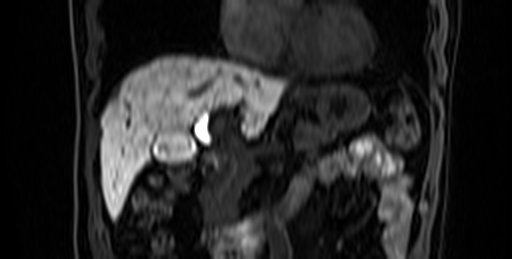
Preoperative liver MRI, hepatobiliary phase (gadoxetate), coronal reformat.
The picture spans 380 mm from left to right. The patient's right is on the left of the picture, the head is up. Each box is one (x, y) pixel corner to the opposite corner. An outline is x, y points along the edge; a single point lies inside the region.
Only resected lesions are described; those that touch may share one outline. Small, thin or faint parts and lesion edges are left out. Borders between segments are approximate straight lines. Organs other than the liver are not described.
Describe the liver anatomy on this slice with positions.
Segment I occupies (240, 113) to (267, 137). Segment II lies at (232, 65) to (285, 105). Segment III: outline 242,105 274,105 275,108 267,117 262,116 260,112 242,112. Segment IV is seen at outline 204,57 209,61 229,61 231,65 235,65 237,91 231,104 219,104 217,108 211,108 209,112 200,116 196,110. Segment V: outline 102,121 191,122 182,133 153,134 149,146 149,160 133,175 116,218 112,217 106,205 102,189. Segment VIII occupies (102, 53) to (203, 121). Liver lesion: outline 115,89 120,89 121,91 119,95 117,96 114,100 111,100 110,98 114,95 114,90, in segment VIII, longest diameter 10 mm here, hypointense to the surrounding liver.